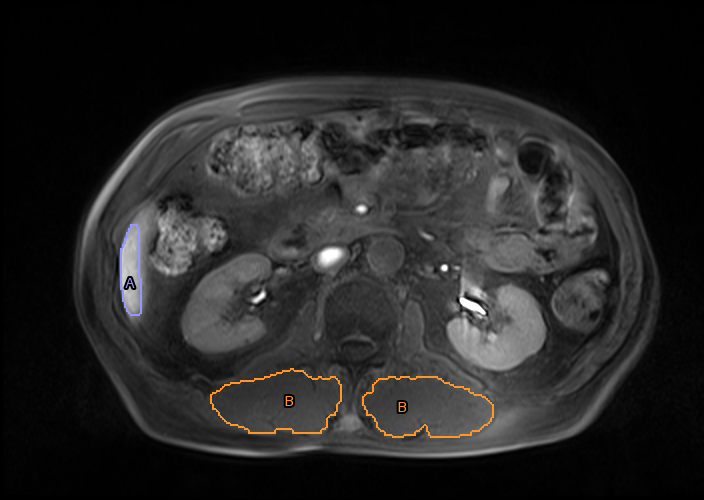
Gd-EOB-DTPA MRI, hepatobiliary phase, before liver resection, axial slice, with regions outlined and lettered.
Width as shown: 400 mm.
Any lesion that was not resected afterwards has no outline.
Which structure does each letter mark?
A: liver
B: back muscle group (paraspinal)